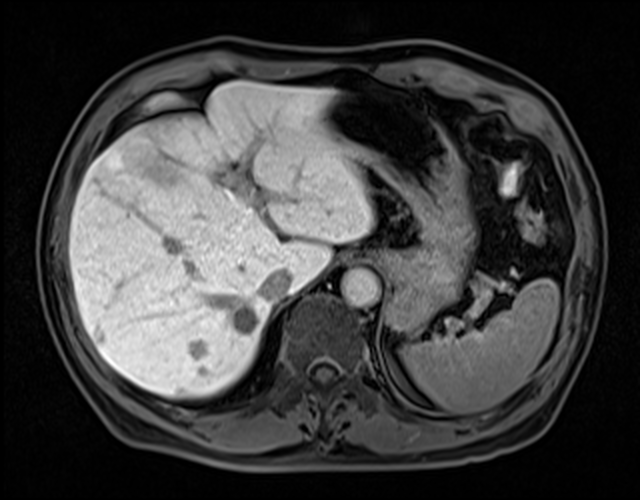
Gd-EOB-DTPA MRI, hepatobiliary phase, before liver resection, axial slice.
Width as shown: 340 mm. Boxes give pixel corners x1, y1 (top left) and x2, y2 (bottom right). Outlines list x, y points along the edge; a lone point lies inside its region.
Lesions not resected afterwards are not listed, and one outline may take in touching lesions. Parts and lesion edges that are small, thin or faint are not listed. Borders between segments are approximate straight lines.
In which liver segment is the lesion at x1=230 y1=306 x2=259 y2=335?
Segment VII.
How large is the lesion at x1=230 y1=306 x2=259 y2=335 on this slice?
About 17 mm.
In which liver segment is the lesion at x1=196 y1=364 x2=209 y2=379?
Segment VII.
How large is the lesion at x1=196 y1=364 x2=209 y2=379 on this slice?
About 8 mm.
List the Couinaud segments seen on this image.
Segments I, II, IV, VII and VIII.
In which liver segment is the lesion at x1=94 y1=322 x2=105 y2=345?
Segment VII.
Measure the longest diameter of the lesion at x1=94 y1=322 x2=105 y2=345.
About 13 mm.
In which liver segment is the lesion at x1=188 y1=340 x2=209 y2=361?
Segment VII.
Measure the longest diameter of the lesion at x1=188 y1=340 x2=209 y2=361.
About 12 mm.
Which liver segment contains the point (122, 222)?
Segment VIII (right anterior section, superior).
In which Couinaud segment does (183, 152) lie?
Segment IV (left medial section).